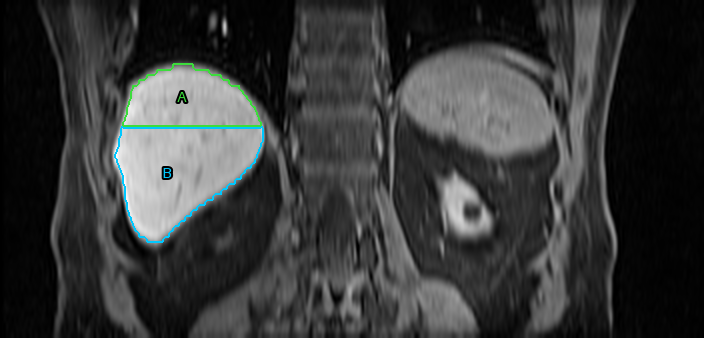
Hepatobiliary-phase MRI of the liver with Gd-EOB-DTPA, coronal reconstruction from the axial series, with regions outlined and lettered.
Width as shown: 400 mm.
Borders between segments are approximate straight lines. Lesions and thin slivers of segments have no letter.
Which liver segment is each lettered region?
A: segment VII
B: segment VI